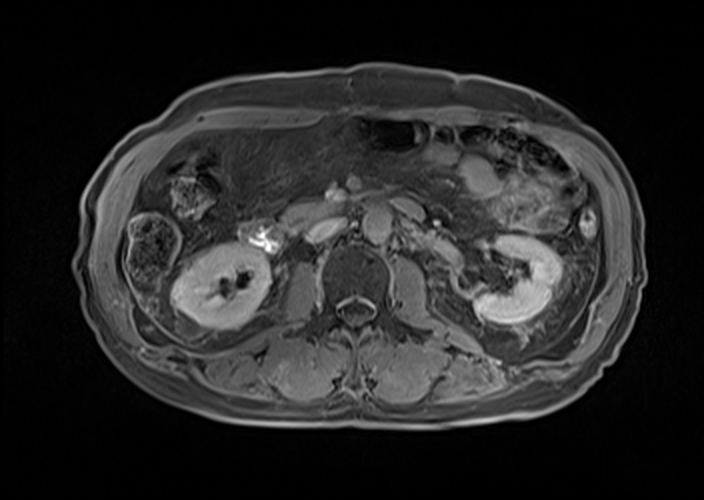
Hepatobiliary-phase MRI of the liver with Gd-EOB-DTPA, transverse slice.
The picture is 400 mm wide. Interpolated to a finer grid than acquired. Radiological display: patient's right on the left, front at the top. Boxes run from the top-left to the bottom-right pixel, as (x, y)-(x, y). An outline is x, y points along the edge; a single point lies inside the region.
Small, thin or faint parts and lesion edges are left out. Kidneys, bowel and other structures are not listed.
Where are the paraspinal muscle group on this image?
Right paraspinal muscle group: outline (322, 342) (345, 348) (349, 369) (333, 380) (331, 393) (313, 401) (286, 401) (275, 389) (270, 389) (263, 401) (232, 395) (208, 377) (208, 370) (216, 364) (259, 358) (257, 365) (265, 368) (268, 354) (278, 348) (313, 352). The left paraspinal muscle group is seen at outline (382, 342) (396, 348) (437, 346) (450, 358) (477, 360) (493, 366) (503, 385) (491, 395) (442, 403) (436, 397) (436, 384) (444, 380) (432, 379) (419, 403) (380, 401) (374, 393) (376, 386) (364, 373) (364, 350).